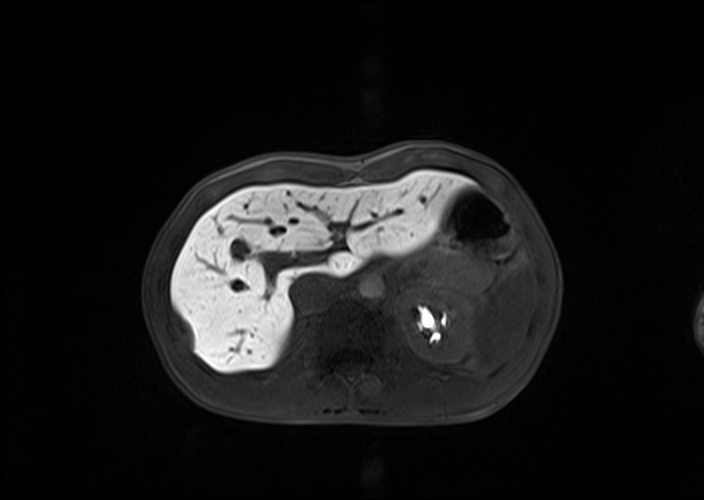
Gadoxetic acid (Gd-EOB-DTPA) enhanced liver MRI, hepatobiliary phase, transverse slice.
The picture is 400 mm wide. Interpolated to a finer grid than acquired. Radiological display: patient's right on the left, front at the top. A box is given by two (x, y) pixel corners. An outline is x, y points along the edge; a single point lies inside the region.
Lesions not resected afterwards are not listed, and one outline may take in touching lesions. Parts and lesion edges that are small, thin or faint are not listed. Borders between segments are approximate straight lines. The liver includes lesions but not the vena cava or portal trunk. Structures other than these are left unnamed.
The liver is seen at outline (410, 170) (445, 170) (471, 180) (421, 249) (399, 259) (370, 257) (361, 269) (345, 277) (313, 271) (298, 275) (289, 286) (293, 329) (281, 357) (267, 367) (226, 373) (192, 353) (190, 328) (176, 315) (170, 301) (170, 280) (182, 244) (212, 206) (254, 186) (363, 188) (401, 178). The spleen is seen at outline (516, 272) (529, 280) (529, 317) (525, 331) (521, 332) (513, 349) (499, 357) (490, 357) (482, 349) (480, 336) (494, 309) (496, 294).